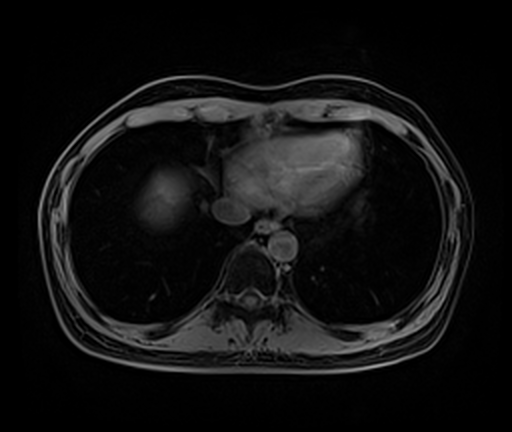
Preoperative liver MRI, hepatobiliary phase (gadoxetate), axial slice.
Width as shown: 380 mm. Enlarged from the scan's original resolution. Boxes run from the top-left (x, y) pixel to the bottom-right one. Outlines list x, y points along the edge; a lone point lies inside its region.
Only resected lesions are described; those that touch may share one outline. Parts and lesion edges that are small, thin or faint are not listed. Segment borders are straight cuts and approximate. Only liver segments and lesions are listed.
Segment VII: outline 142,200 144,202 151,202 152,204 159,204 160,206 167,206 168,208 177,210 173,223 167,227 152,227 151,225 148,225 140,215 140,204 142,203. Segment VIII lies at (142, 172) to (187, 209).
This slice passes through no resected lesion.